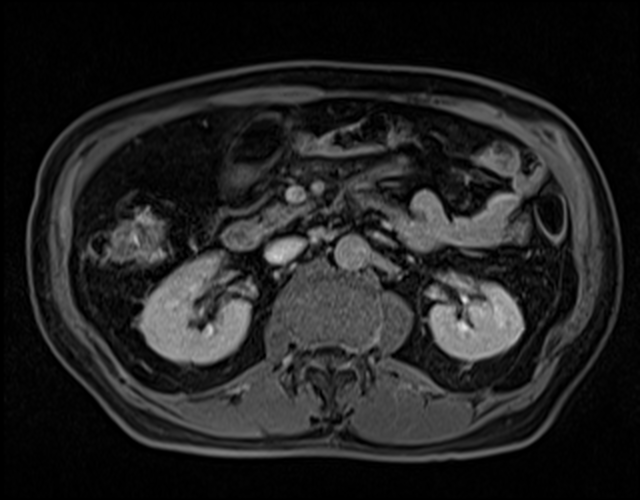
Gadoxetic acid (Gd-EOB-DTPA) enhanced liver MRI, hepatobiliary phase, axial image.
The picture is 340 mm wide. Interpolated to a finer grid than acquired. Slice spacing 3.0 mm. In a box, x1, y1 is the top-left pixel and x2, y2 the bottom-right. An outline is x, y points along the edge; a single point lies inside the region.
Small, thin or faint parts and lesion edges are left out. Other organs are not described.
Right paraspinal muscle group: outline 264,380 281,382 290,396 309,384 321,400 321,419 312,415 311,429 305,433 260,437 212,431 188,421 176,409 184,402 195,404 220,398 235,402 248,386. Left paraspinal muscle group: outline 386,376 405,380 423,390 430,400 441,400 444,396 469,398 473,413 457,431 441,437 402,441 364,435 356,429 352,416 340,407 338,392 353,384 369,394 372,386.